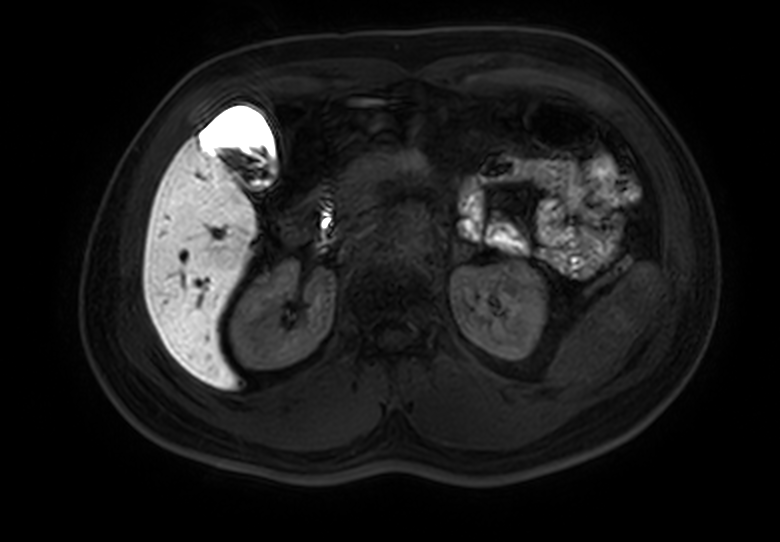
Gadoxetic acid (Gd-EOB-DTPA) enhanced liver MRI, hepatobiliary phase, transverse slice.
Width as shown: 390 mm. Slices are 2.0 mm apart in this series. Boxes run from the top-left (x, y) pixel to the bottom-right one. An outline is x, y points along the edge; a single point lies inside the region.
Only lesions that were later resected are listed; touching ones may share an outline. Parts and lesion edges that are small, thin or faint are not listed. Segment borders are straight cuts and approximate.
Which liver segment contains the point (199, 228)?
S5.
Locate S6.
(144, 276) to (241, 389).
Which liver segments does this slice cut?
S5 and S6.